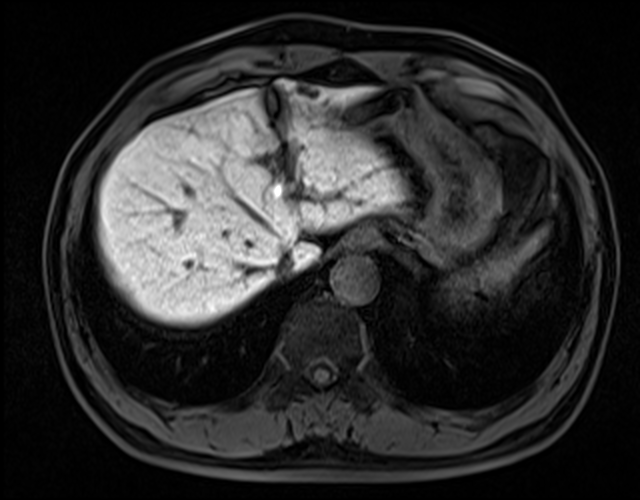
Liver MRI in the hepatobiliary phase after gadoxetic acid, transverse slice.
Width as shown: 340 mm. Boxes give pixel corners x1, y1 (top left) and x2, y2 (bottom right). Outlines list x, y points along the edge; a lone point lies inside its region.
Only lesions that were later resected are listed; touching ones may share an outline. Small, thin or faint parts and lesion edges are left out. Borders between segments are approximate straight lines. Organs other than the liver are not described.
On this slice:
- Segment 1: outline 300,242 311,242 312,244 317,244 321,250 321,255 317,259 310,261 305,267 296,269 294,267 294,256 290,253 290,248 293,248
- Segment 2: outline 282,78 320,86 373,86 385,90 348,109 345,117 355,133 389,160 399,174 405,195 397,205 368,211 325,233 304,231
- Segment 4: outline 278,78 283,84 291,149 286,147 279,152 277,169 289,195 299,196 303,224 293,247 152,125 156,120 199,108 244,88 263,90 267,115 275,118 278,96 272,82
- Segment 7: outline 104,268 271,268 273,275 259,293 235,309 195,327 174,327 142,313 110,281
- Segment 8: outline 148,124 275,230 284,242 291,244 275,267 102,265 94,227 96,188 114,156
- Liver lesion: outline 298,82 305,82 310,88 315,88 319,92 319,95 315,99 308,99 307,97 300,97 296,93 296,90 298,89; lying in segment 2; longest diameter 13 mm here; hypointense to the surrounding liver